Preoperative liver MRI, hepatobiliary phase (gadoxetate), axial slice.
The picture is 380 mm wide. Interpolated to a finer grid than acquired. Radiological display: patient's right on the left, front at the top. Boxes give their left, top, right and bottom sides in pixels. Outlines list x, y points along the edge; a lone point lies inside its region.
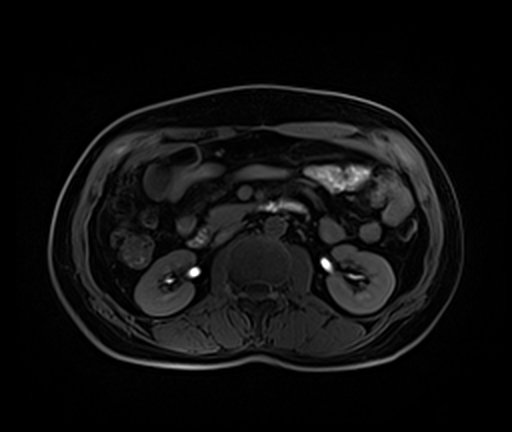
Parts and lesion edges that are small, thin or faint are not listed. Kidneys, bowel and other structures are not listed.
The right paraspinal muscle group occupies left=154, top=310, right=251, bottom=351. The left paraspinal muscle group occupies left=270, top=310, right=365, bottom=351.